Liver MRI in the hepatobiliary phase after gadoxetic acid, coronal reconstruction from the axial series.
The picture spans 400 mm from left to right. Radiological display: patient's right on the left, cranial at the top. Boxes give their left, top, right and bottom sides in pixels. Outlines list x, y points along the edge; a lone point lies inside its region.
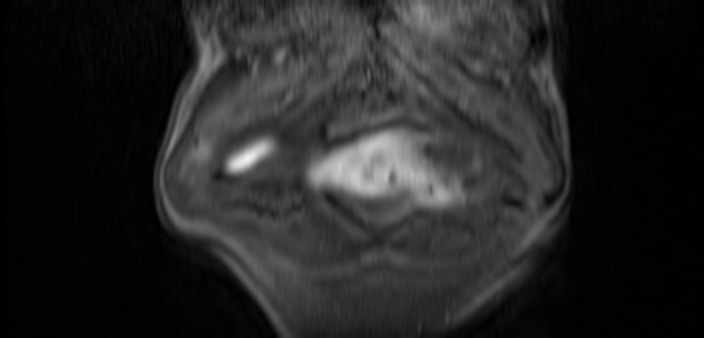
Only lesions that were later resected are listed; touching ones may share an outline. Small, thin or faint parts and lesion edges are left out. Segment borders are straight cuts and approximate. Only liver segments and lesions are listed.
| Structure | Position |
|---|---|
| segment II | outline (391, 121) (418, 121) (421, 127) (440, 127) (453, 137) (470, 137) (473, 146) (482, 148) (487, 157) (286, 157) (288, 149) (294, 146) (293, 137) (366, 137) (366, 131) (343, 131) (342, 128) (388, 127) |
| segment III | outline (297, 158) (490, 158) (495, 183) (493, 194) (486, 200) (477, 200) (474, 205) (397, 205) (394, 200) (333, 200) (330, 194) (318, 194) (316, 189) (296, 188) (298, 175) (294, 165) |
| segment IV | outline (249, 137) (290, 137) (293, 146) (287, 149) (285, 157) (271, 157) (268, 163) (261, 163) (250, 173) (223, 173) (223, 169) (232, 167) (226, 162) (228, 154) (233, 148) (240, 148) |
| hepatic lesion | outline (419, 127) (440, 127) (453, 137) (470, 137) (483, 157) (491, 159) (493, 194) (451, 200) (446, 189) (423, 189) (426, 180) (417, 179) (412, 167) (420, 154) (406, 146) (406, 138); lying in segment III with extension into segment II; 59 mm across on this slice; hypointense to the surrounding liver |